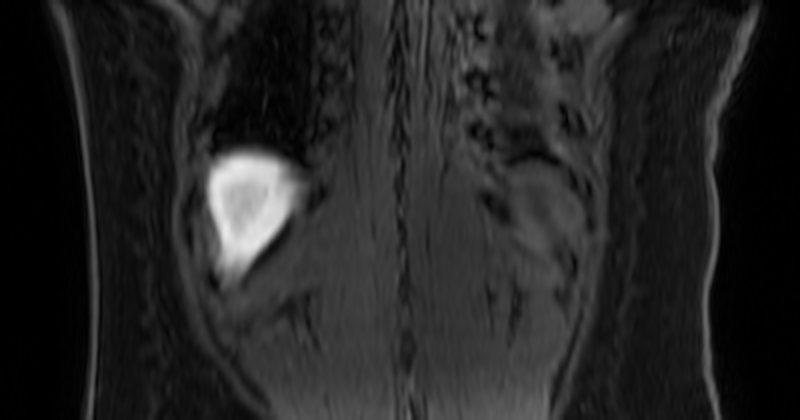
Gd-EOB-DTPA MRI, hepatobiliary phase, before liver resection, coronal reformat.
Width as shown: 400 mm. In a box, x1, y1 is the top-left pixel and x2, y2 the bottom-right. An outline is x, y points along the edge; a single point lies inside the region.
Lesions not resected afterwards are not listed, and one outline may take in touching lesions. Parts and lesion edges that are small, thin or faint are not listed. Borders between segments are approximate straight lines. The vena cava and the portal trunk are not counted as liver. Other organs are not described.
{"liver": "x1=210 y1=156 x2=289 y2=263"}